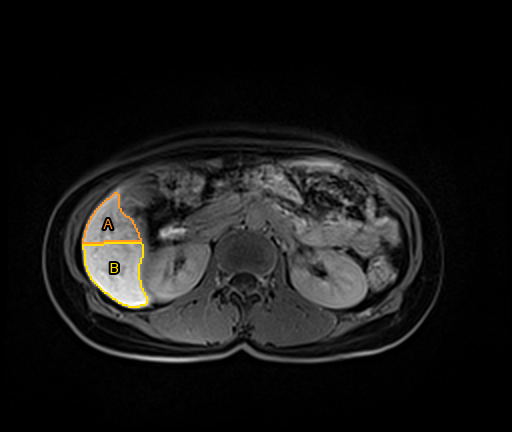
Gadoxetic acid (Gd-EOB-DTPA) enhanced liver MRI, hepatobiliary phase, transverse slice, with regions outlined and lettered.
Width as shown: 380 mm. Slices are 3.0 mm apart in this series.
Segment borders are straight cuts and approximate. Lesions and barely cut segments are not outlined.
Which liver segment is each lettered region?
A: segment V
B: segment VI